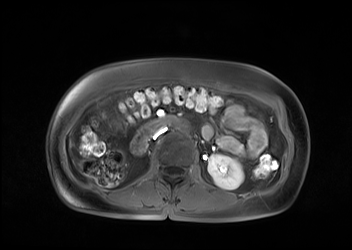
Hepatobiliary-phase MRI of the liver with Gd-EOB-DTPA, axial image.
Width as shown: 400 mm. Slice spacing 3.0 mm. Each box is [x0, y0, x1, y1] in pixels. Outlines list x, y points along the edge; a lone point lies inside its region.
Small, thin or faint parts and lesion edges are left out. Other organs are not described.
{"right paraspinal musculature": "(146, 193)", "left paraspinal musculature": "(197, 197)"}